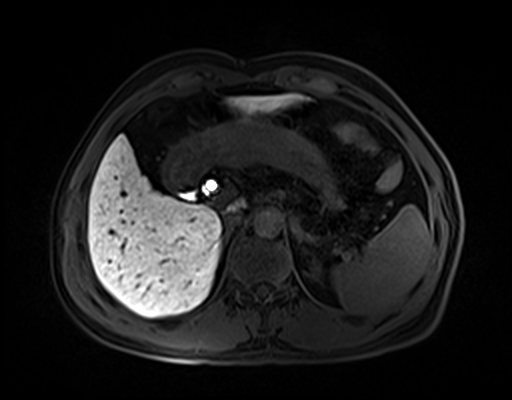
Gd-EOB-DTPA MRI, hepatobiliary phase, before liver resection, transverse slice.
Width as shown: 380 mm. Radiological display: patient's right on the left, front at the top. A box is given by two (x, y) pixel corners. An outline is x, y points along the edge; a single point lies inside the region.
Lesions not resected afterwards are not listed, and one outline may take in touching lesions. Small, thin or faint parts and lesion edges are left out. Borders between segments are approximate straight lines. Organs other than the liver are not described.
{"segment III": "outline (280, 94) (299, 94) (303, 96) (303, 99) (294, 101) (285, 107) (276, 107) (271, 111) (254, 111) (253, 113) (246, 113) (228, 103) (230, 98) (237, 98) (238, 96) (279, 96)", "segment V": "outline (118, 136) (125, 136) (133, 150) (139, 173) (154, 192) (182, 204) (203, 206) (217, 216) (219, 223) (213, 227) (169, 235) (113, 229) (90, 231) (92, 186) (104, 154)", "segment VI": "outline (218, 224) (217, 259) (209, 289) (205, 297) (191, 309) (153, 317) (142, 315) (120, 301) (100, 281) (94, 269) (90, 253) (90, 232) (109, 230) (169, 236) (213, 228)"}